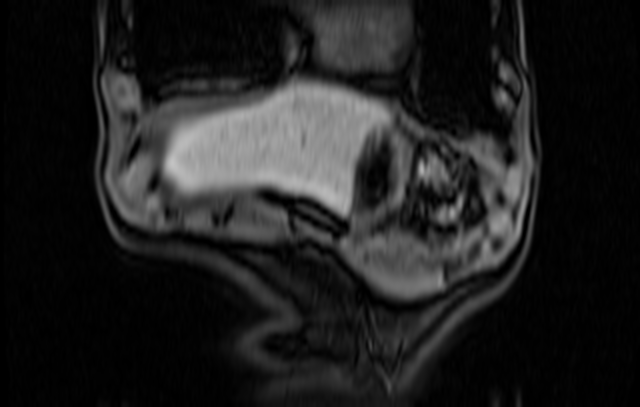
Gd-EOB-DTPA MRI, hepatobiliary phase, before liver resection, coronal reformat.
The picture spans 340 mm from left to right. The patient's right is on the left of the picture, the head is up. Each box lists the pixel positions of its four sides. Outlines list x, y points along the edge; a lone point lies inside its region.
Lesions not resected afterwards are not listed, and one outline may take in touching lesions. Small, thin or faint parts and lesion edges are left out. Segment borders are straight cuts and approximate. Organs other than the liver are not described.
{"S2": "(308, 116)", "S3": "(327, 177)", "S4": "(193, 146)"}
No lesion that was later resected is cut by this slice.